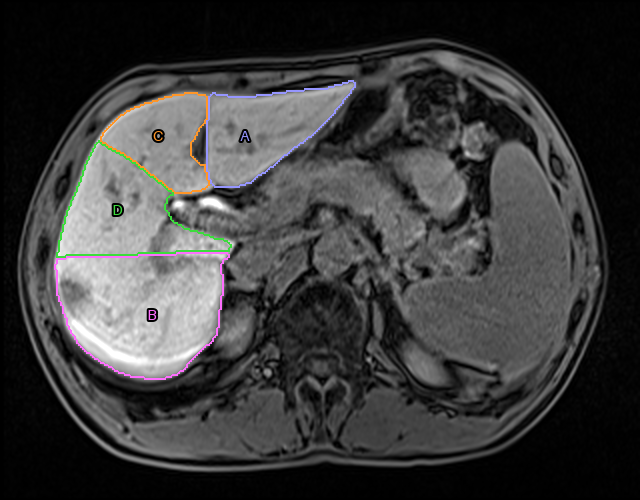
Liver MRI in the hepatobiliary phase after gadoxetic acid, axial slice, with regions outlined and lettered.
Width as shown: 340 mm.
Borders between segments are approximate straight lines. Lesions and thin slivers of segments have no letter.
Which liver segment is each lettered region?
A: segment III
B: segment VI
C: segment IV
D: segment V